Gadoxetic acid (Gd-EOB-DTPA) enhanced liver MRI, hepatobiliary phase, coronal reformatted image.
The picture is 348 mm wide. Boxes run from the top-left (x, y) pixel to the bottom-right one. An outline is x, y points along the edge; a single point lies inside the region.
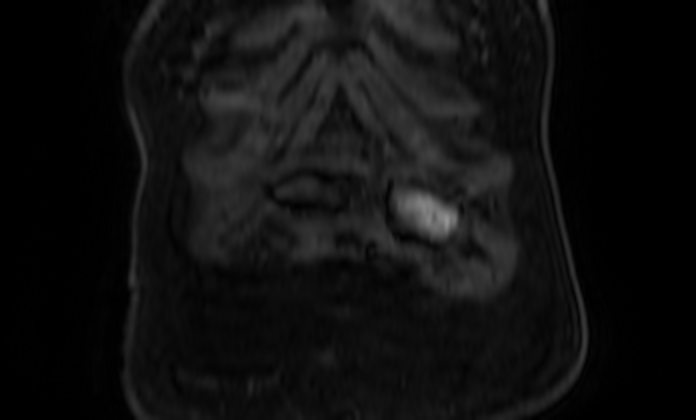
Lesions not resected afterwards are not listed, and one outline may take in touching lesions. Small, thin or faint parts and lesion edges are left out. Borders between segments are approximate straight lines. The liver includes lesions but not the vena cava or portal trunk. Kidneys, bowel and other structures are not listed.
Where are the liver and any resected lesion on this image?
Liver: (396, 196) to (455, 235).
No resected lesion lies on this slice.